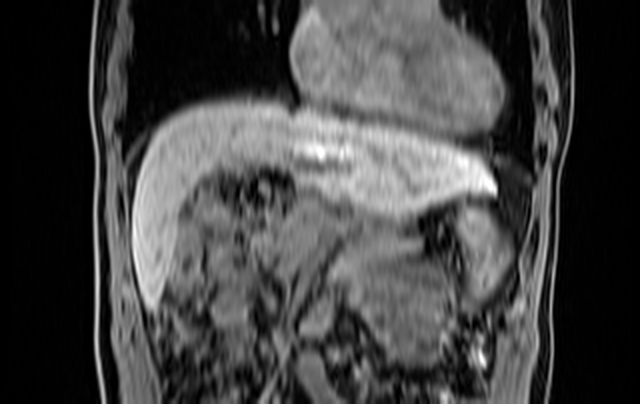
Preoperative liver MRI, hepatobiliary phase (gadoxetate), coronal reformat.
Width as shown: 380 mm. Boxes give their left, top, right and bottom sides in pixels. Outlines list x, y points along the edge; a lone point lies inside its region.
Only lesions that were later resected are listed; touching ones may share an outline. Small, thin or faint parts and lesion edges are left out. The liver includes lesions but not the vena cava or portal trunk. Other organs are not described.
The liver occupies outline (255, 101) (276, 101) (289, 116) (330, 111) (343, 121) (400, 121) (413, 131) (434, 131) (432, 141) (481, 157) (497, 190) (494, 196) (463, 191) (446, 206) (385, 221) (374, 211) (297, 191) (292, 173) (279, 166) (211, 171) (181, 198) (165, 286) (149, 312) (132, 246) (144, 147) (181, 111).
No lesion that was later resected is cut by this slice.